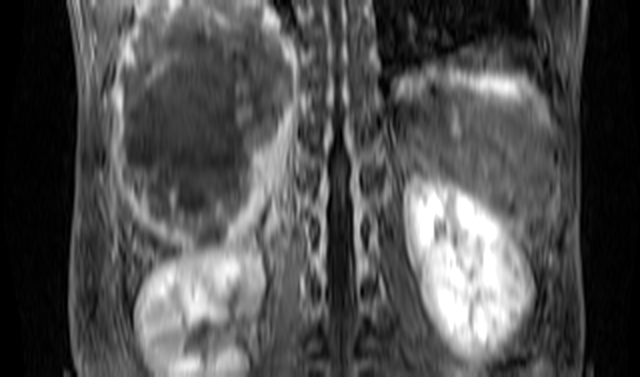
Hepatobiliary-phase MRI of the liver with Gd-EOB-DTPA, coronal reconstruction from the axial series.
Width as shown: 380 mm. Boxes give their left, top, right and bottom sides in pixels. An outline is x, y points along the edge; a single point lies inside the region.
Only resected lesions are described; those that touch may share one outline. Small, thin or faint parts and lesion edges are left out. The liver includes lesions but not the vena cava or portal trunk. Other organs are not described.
The liver is seen at outline (142, 0) (267, 0) (279, 27) (293, 30) (287, 45) (297, 104) (275, 187) (265, 189) (269, 198) (257, 213) (263, 222) (244, 235) (227, 235) (220, 246) (157, 241) (162, 229) (143, 229) (132, 222) (132, 211) (121, 211) (110, 198) (116, 189) (104, 154) (114, 145) (108, 139) (112, 66) and outline (449, 71) (504, 71) (507, 77) (524, 77) (539, 89) (539, 99) (544, 100) (547, 107) (545, 116) (532, 116) (533, 112) (540, 110) (539, 99) (495, 99) (492, 93) (479, 93) (476, 87) (465, 87) (462, 81) (449, 81). The spleen lies at outline (395, 106) (544, 106) (557, 148) (545, 210) (561, 234) (531, 235) (528, 205) (507, 217) (482, 193) (446, 187) (428, 158) (401, 158) (398, 142) (406, 131). The hepatic lesion is seen at outline (142, 0) (267, 0) (279, 27) (293, 30) (283, 51) (295, 60) (295, 104) (275, 145) (255, 154) (251, 169) (261, 187) (220, 246) (165, 235) (142, 216) (144, 195) (124, 187) (136, 178) (120, 175) (122, 89) (112, 66), measuring 154 mm on this slice, hypointense relative to the liver.